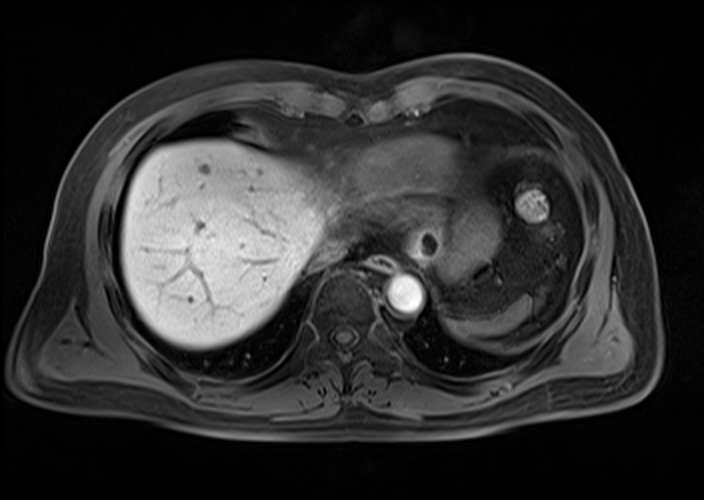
Hepatobiliary-phase MRI of the liver with Gd-EOB-DTPA, axial image.
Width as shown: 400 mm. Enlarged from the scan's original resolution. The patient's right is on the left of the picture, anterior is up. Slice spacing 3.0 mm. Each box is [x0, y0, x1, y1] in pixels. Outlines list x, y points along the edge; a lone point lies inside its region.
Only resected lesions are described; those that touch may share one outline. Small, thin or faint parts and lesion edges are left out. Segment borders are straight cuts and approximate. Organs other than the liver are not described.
Segment II lies at (427, 244). Segment IV: outline 192,140 229,140 241,144 293,174 323,208 323,233 315,249 308,253 303,247 142,171 142,164 154,150. Segment VII is seen at outline 288,272 295,272 295,275 275,309 249,331 215,345 190,347 170,341 144,319 136,305 140,300. Segment VIII occupies outline 140,170 303,248 309,259 301,271 134,301 122,275 120,248 124,204 134,176.
No resected lesion lies on this slice.